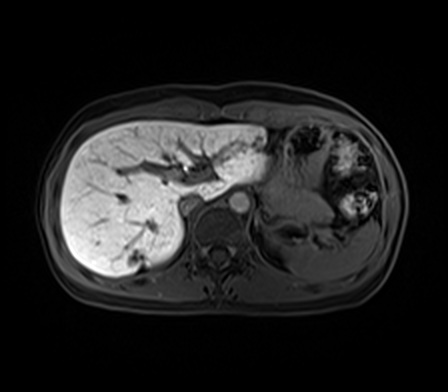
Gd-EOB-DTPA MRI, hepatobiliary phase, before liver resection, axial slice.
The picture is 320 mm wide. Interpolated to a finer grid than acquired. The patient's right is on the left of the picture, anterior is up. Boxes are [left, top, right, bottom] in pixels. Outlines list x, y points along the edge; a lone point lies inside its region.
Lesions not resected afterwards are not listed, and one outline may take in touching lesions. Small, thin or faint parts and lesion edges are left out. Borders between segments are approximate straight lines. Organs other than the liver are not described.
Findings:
- Segment I: (208, 190)
- Segment III: (238, 151)
- Segment IV: (179, 139)
- Segment VII: (113, 235)
- Segment VIII: (113, 162)
- Hepatic lesion: [126, 248, 147, 267]; lying in segment VII; longest diameter 16 mm here; hypointense to the surrounding liver